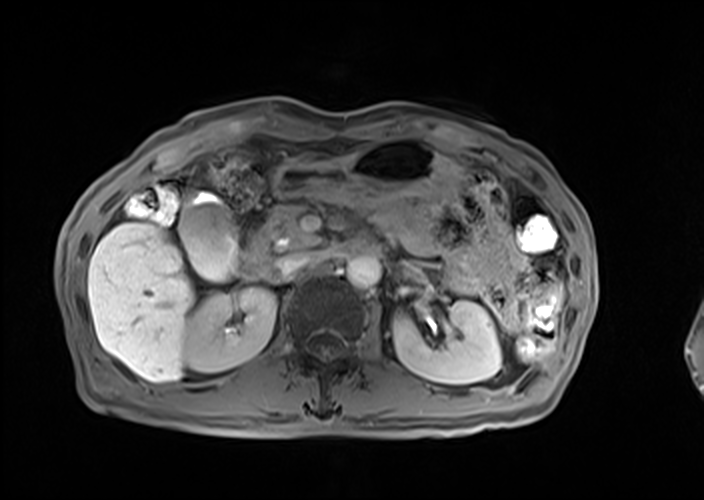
Gadoxetic acid (Gd-EOB-DTPA) enhanced liver MRI, hepatobiliary phase, axial slice.
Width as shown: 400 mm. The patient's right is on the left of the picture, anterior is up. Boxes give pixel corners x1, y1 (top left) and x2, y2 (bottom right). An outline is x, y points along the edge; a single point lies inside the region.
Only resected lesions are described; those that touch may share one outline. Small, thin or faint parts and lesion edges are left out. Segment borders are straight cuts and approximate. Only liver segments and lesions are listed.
Located structures:
- Segment V: x1=88 y1=222 x2=185 y2=293
- Segment VI: x1=90 y1=286 x2=195 y2=381
No lesion that was later resected is cut by this slice.